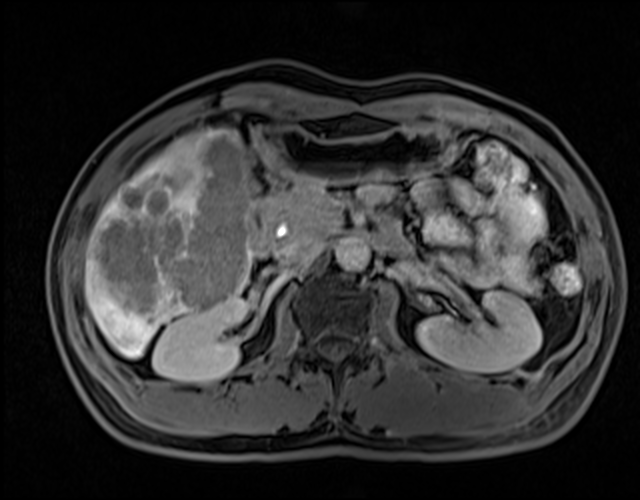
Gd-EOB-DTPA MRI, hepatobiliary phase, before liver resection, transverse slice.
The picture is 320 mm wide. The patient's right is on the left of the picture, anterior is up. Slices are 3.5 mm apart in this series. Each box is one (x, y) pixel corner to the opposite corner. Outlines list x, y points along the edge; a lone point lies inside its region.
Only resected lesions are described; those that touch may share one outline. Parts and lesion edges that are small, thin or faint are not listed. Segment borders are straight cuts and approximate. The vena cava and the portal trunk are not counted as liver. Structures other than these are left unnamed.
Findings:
- Liver: outline 206,130 233,130 255,156 255,165 249,171 259,182 259,221 249,252 249,281 235,297 219,305 170,317 149,332 139,353 128,355 110,341 88,303 86,246 94,222 120,186 137,176 162,150
- Right paraspinal muscle group (erector spinae): outline 300,372 321,378 327,384 329,399 315,419 299,431 290,429 287,423 269,431 190,429 156,421 142,409 142,392 146,390 211,392 220,384 249,386 258,378 293,386
- Left paraspinal muscle group (erector spinae): outline 374,360 382,376 396,364 407,364 418,374 517,388 527,400 527,413 513,425 487,431 386,435 386,428 376,423 364,433 354,421 358,408 348,411 344,394 348,382 365,374
- Lesion: outline 218,132 255,156 247,277 223,303 159,325 118,311 141,340 124,351 104,327 108,308 88,295 92,234 124,182 176,166 193,183 171,205 195,214 196,184 212,175 196,148; in segment 5 with extension into segment 6; longest diameter 120 mm here